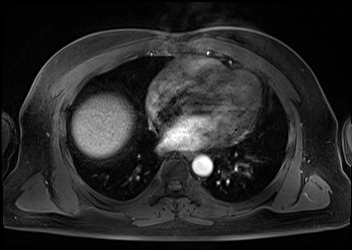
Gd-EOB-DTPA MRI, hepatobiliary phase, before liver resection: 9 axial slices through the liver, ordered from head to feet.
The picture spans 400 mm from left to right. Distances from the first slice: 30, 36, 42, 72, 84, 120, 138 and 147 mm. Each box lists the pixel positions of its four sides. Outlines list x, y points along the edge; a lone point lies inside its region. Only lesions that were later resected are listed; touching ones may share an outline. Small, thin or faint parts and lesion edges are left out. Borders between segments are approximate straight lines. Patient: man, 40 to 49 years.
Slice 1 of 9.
Seen here: Couinaud segments VII and VIII.
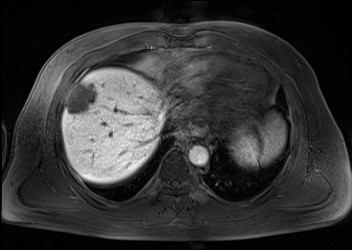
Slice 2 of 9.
Seen here: Couinaud segments IV, VII and VIII. Lesion at left=66, top=82, right=97, bottom=113, located in Couinaud segment VIII, 43 mm across on this slice, darker than the surrounding parenchyma.
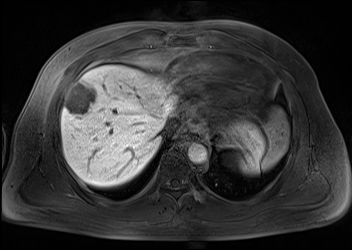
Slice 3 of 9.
Seen here: Couinaud segments II, IV, VII and VIII. Lesion at left=65, top=82, right=96, bottom=114, in Couinaud segment VIII, longest diameter 42 mm here, hypointense to the surrounding liver.
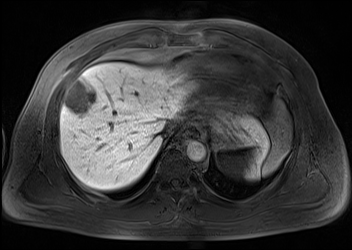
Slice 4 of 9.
Seen here: Couinaud segments II, IV, VII and VIII. Lesion at left=64, top=81, right=96, bottom=114, located in Couinaud segment VIII, measuring 40 mm on this slice, hypointense to the surrounding liver.
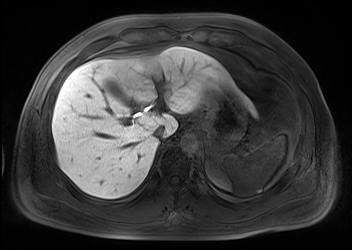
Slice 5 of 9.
Seen here: Couinaud segments I, III, IV, VII and VIII.
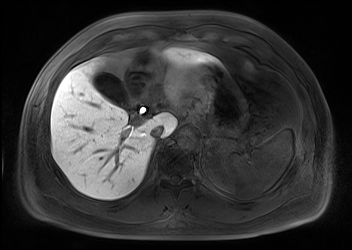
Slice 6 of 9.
Seen here: Couinaud segments I, III, IV, V and VI.
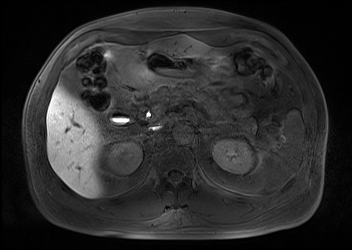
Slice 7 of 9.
Seen here: Couinaud segments V and VI.
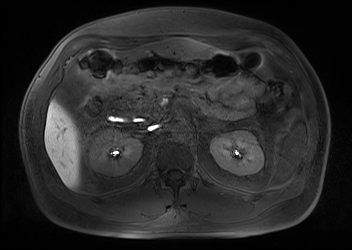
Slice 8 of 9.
Seen here: Couinaud segments V and VI.
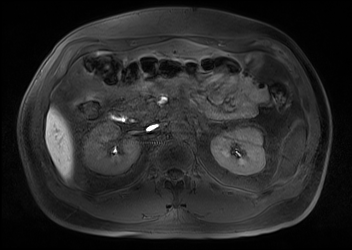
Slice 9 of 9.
Seen here: the liver.
Overall: lesion in Couinaud segment VIII, up to 44 mm across; later resected. Pathology after resection: hepatocellular carcinoma.